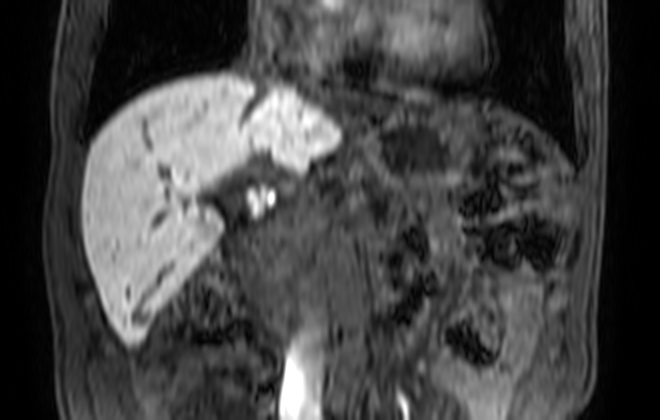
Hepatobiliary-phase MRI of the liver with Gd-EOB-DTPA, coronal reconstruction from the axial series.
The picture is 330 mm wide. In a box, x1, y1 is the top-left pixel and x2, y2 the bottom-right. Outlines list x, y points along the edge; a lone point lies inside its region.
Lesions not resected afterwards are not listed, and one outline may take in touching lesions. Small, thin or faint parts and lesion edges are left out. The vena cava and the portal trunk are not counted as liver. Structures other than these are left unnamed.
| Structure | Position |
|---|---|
| liver | outline 197,72 238,76 251,85 253,104 275,88 314,100 325,109 337,142 315,155 300,175 259,147 244,163 201,187 193,198 221,221 221,230 183,282 155,309 143,338 127,343 102,302 86,254 82,193 88,153 104,125 127,104 159,84 |
| liver lesion | outline 135,308 150,308 151,309 151,318 146,327 133,327 132,326 132,313; longest diameter 13 mm here; darker than the surrounding parenchyma |